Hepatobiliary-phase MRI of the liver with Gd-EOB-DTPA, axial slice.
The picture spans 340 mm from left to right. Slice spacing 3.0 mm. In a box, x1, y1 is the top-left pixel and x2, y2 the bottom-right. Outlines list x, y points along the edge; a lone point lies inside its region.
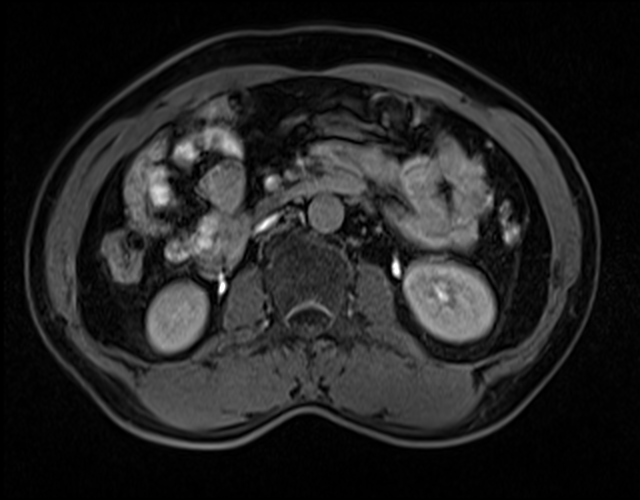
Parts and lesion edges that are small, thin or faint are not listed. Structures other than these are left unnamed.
On this slice:
- Right back muscle group (paraspinal): x1=146 y1=348 x2=307 y2=427
- Left back muscle group (paraspinal): x1=316 y1=348 x2=473 y2=427